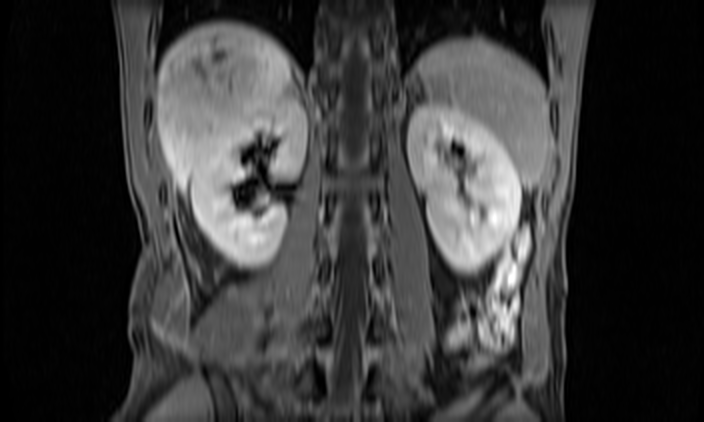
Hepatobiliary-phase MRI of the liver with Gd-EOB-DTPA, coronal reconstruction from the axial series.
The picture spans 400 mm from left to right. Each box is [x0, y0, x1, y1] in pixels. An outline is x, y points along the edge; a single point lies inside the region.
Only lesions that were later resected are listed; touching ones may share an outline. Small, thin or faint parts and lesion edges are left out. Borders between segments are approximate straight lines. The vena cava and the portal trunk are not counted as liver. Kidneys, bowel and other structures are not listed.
{"liver": "outline 197,26 248,26 285,54 291,77 285,80 287,88 279,91 283,98 277,101 277,109 269,112 268,120 245,120 242,126 222,126 215,133 191,164 181,189 172,177 168,159 162,156 158,75 170,48", "spleen": "outline 453,42 490,42 497,53 533,75 531,83 543,91 541,114 547,127 536,173 524,172 520,159 495,126 489,126 480,115 457,110 448,94 424,83 424,59"}